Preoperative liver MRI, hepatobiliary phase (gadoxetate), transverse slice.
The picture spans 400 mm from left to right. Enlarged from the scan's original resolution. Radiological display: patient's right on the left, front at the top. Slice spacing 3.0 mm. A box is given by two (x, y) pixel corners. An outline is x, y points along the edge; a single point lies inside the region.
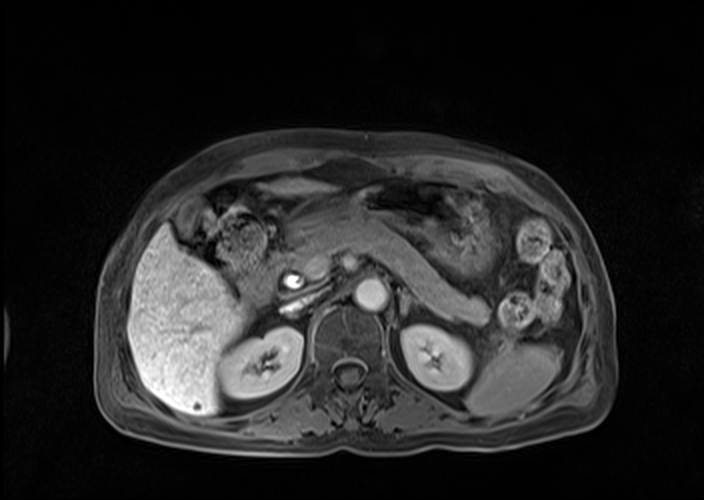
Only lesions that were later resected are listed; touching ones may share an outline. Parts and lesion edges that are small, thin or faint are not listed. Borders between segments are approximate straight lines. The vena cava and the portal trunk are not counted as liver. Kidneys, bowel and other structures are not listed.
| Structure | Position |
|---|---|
| liver | outline (162, 224) (169, 226) (177, 247) (184, 254) (197, 258) (217, 274) (233, 296) (235, 313) (247, 318) (243, 331) (219, 358) (215, 372) (217, 413) (213, 415) (184, 413) (152, 395) (140, 381) (130, 349) (126, 318) (132, 303) (134, 274) (144, 248) and outline (284, 176) (299, 176) (310, 180) (331, 182) (332, 184) (339, 184) (341, 189) (329, 193) (314, 193) (313, 195) (274, 195) (254, 185) (268, 180) (275, 180) (276, 178) (283, 178) |
| spleen | outline (526, 348) (549, 352) (553, 364) (549, 381) (533, 397) (504, 409) (503, 413) (478, 413) (470, 405) (470, 392) (478, 383) (482, 368) (493, 364) (496, 358) |
| right paraspinal muscle group | outline (306, 396) (311, 398) (312, 412) (327, 412) (328, 404) (339, 398) (345, 414) (343, 423) (334, 421) (335, 429) (327, 433) (306, 431) (299, 437) (260, 437) (244, 433) (250, 426) (273, 420) (288, 404) |
| left paraspinal muscle group | outline (404, 394) (418, 404) (429, 406) (444, 420) (455, 420) (465, 427) (439, 431) (396, 429) (388, 433) (377, 421) (366, 423) (362, 415) (364, 402) (375, 402) (379, 406) (377, 413) (383, 414) (395, 410) (398, 398) |
No resected lesion lies on this slice.